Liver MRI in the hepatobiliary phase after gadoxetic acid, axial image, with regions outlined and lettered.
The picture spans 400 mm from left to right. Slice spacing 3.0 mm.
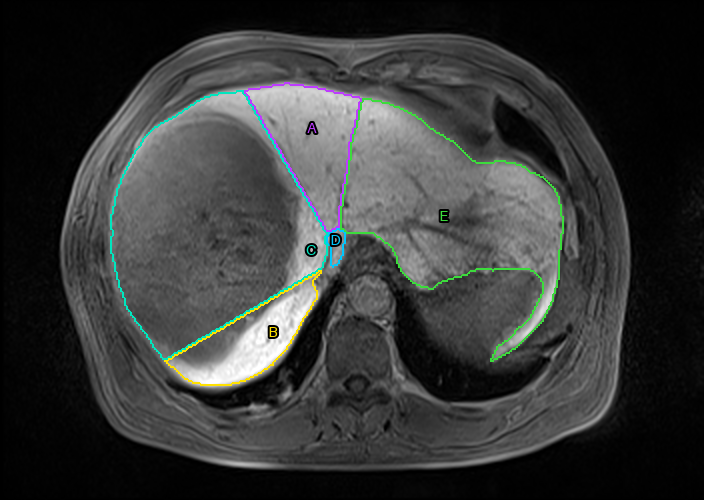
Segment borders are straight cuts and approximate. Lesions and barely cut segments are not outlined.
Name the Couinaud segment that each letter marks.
A: segment 4
B: segment 7
C: segment 8
D: segment 1
E: segment 2